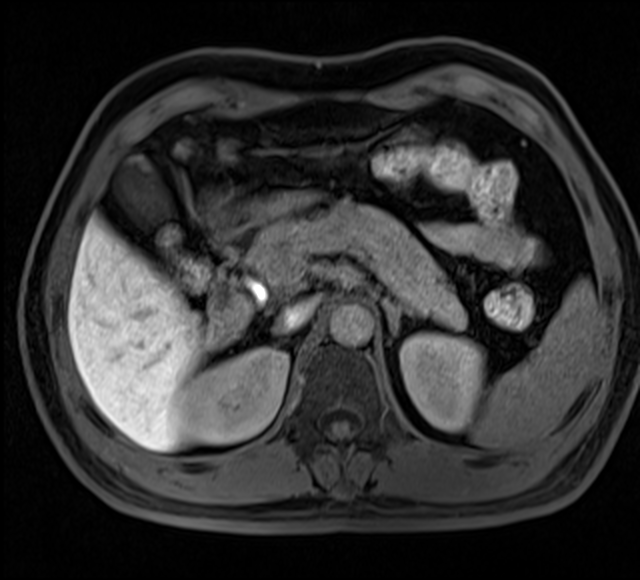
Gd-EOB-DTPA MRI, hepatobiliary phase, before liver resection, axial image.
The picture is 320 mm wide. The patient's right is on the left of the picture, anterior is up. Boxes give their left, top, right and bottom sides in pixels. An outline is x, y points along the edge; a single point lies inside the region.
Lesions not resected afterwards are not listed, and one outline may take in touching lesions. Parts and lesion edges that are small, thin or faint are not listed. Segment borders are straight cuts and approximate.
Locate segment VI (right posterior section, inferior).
Outline (194, 352) (175, 388) (177, 441) (169, 449) (150, 449) (126, 435) (98, 407) (82, 377).
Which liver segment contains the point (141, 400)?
Segment VI (right posterior section, inferior).
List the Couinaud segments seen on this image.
Segments V and VI.
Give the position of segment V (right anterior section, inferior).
Outline (92, 220) (99, 222) (160, 284) (171, 290) (179, 302) (185, 331) (193, 342) (193, 353) (89, 375) (80, 373) (68, 329) (68, 304) (80, 244).
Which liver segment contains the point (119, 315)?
Segment V (right anterior section, inferior).